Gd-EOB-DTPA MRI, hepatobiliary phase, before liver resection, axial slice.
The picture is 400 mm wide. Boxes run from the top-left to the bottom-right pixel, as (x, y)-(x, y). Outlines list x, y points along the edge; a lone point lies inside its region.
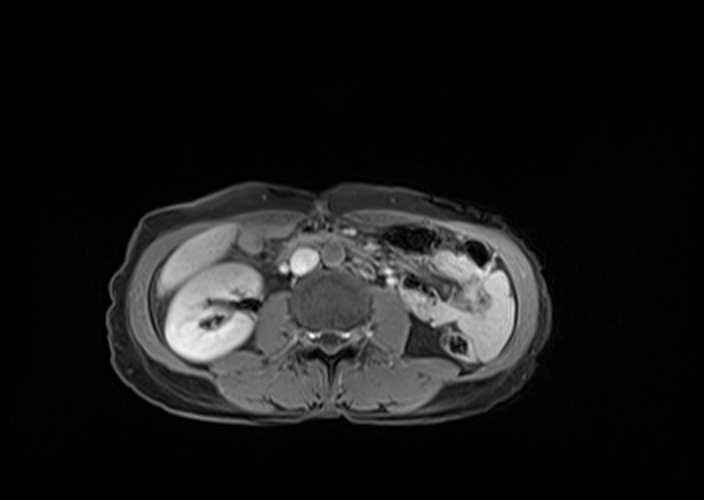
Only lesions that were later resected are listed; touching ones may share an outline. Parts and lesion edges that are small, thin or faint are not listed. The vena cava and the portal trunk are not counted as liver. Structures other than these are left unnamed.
{"liver": "outline (220, 226) (233, 228) (233, 237) (227, 247) (213, 261) (186, 275) (165, 297) (160, 297) (156, 293) (156, 284) (170, 258) (192, 238)", "right paraspinal musculature": "outline (274, 356) (287, 358) (290, 362) (313, 364) (321, 370) (321, 401) (317, 405) (284, 409) (266, 403) (265, 411) (244, 411) (239, 405) (220, 397) (216, 376) (235, 374) (240, 370) (261, 372)", "left paraspinal musculature": "outline (372, 358) (381, 358) (392, 370) (415, 368) (428, 374) (433, 370) (435, 383) (409, 411) (390, 411) (387, 403) (369, 409) (352, 409) (340, 403) (334, 389) (338, 372) (344, 368) (359, 372) (364, 369) (364, 362)"}
No lesion that was later resected is cut by this slice.